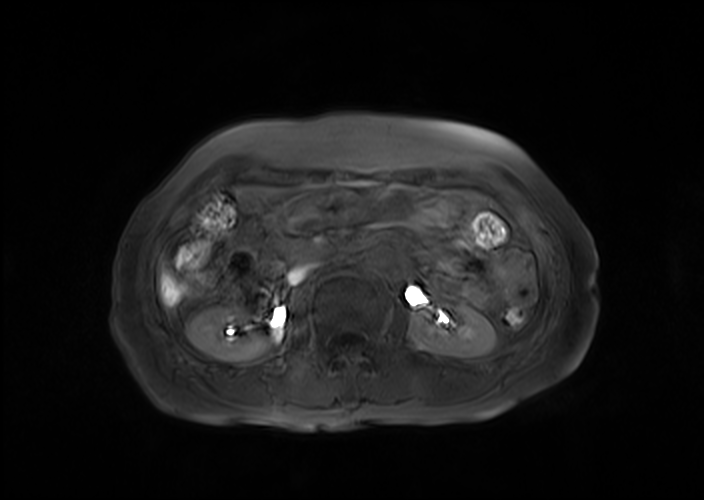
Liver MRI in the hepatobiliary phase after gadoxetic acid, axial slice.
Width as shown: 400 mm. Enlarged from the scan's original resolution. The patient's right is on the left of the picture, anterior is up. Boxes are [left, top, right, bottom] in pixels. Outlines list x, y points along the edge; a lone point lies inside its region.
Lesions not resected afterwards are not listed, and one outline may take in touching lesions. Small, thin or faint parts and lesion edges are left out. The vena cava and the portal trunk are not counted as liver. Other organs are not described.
The right paraspinal musculature lies at (302, 385). The left paraspinal musculature lies at (433, 383).